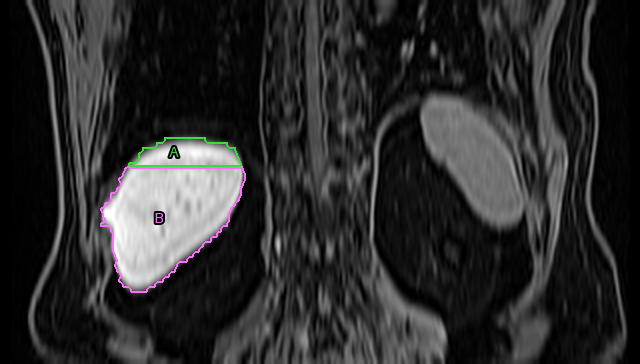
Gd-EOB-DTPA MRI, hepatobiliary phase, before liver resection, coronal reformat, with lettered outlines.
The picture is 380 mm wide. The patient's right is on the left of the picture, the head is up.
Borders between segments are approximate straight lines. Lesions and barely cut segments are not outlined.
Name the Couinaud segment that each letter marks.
A: segment VII
B: segment VI